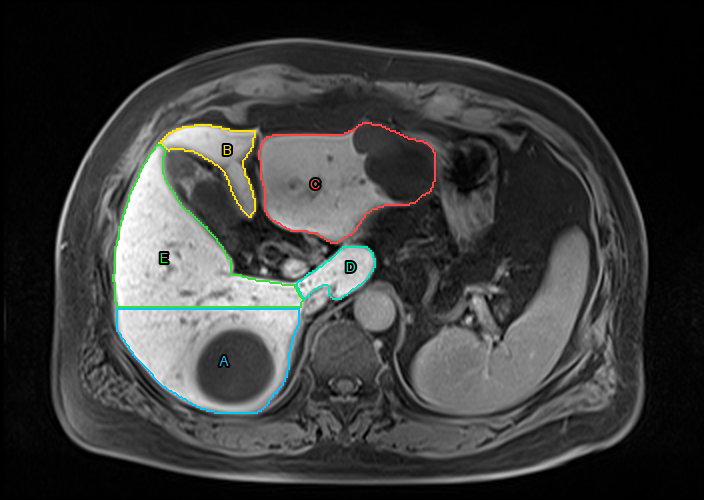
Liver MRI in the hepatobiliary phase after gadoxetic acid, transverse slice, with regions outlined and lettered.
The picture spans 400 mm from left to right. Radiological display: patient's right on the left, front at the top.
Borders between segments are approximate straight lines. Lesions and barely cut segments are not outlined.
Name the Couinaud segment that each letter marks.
A: segment VI (right posterior section, inferior)
B: segment IV (left medial section)
C: segment III (left lateral section, inferior)
D: segment I (caudate lobe)
E: segment V (right anterior section, inferior)